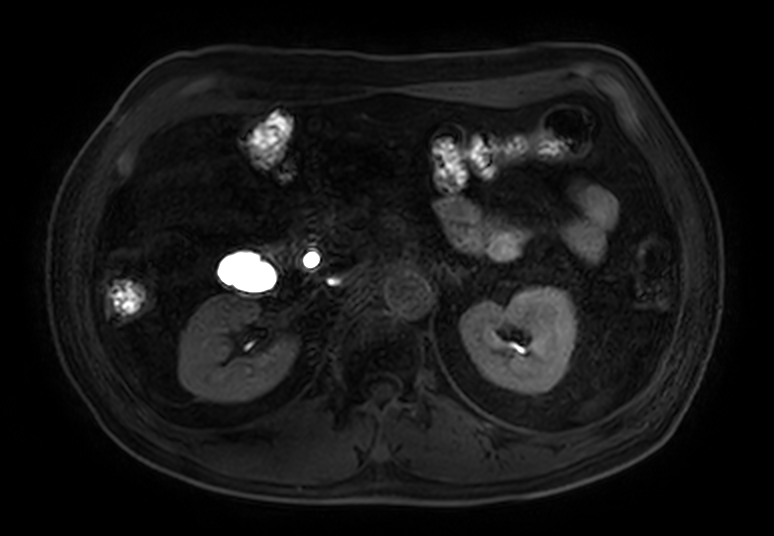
Liver MRI in the hepatobiliary phase after gadoxetic acid, transverse slice.
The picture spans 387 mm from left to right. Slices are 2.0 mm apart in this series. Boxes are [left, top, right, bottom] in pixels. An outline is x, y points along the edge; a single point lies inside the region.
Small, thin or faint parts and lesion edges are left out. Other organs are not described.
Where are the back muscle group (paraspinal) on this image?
The right back muscle group (paraspinal) is seen at outline 318,394 327,394 331,400 334,430 339,432 356,420 373,424 371,443 367,451 357,452 353,473 298,481 238,473 208,459 208,448 251,438. Left back muscle group (paraspinal): outline 434,400 445,400 483,420 500,436 549,448 555,457 527,473 493,477 422,473 398,455 398,448 388,439 388,424 407,420 418,430 427,430 432,423.